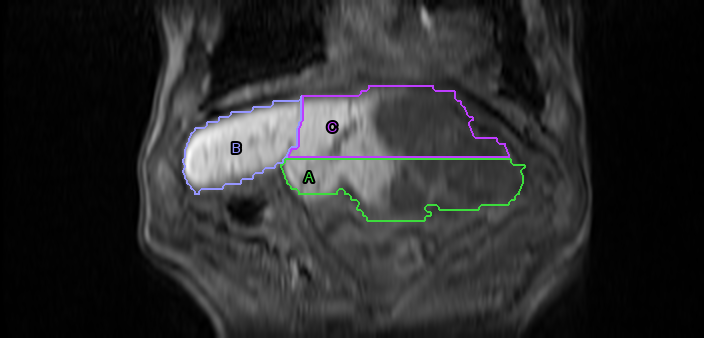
Gadoxetic acid (Gd-EOB-DTPA) enhanced liver MRI, hepatobiliary phase, coronal reformatted image, with lettered outlines.
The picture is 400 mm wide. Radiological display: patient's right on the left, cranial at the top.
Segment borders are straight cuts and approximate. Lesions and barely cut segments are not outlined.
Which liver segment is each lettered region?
A: segment III
B: segment IV
C: segment II